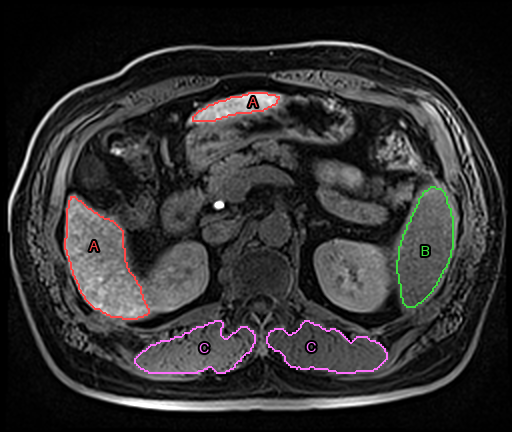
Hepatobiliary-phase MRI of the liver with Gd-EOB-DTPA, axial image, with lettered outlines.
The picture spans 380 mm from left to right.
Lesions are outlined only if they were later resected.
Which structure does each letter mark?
A: liver
B: spleen
C: back muscle group (paraspinal)